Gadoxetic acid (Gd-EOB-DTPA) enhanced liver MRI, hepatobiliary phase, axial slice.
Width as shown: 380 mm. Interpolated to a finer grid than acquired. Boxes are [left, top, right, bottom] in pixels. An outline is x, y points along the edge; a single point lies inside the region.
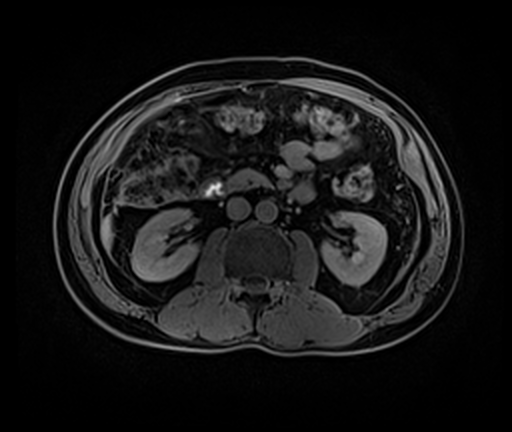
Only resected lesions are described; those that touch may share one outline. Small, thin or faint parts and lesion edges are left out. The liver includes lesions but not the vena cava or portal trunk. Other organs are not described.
{"liver": "[102, 212, 113, 249]", "right paraspinal muscle group (erector spinae)": "[158, 292, 251, 339]", "left paraspinal muscle group (erector spinae)": "[264, 304, 361, 345]"}
No resected lesion lies on this slice.